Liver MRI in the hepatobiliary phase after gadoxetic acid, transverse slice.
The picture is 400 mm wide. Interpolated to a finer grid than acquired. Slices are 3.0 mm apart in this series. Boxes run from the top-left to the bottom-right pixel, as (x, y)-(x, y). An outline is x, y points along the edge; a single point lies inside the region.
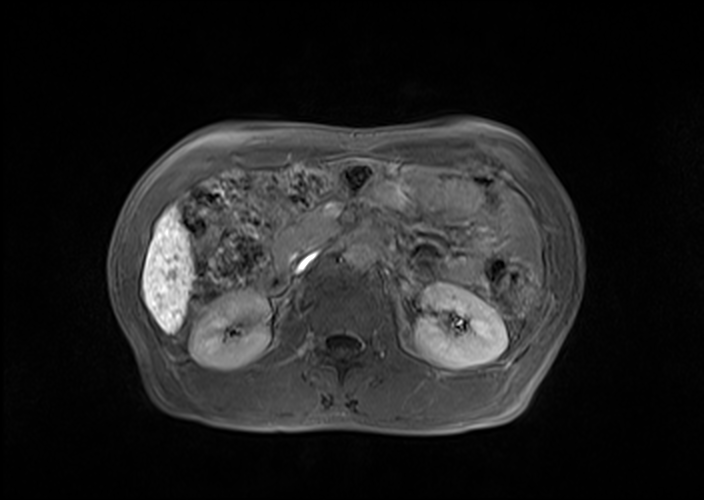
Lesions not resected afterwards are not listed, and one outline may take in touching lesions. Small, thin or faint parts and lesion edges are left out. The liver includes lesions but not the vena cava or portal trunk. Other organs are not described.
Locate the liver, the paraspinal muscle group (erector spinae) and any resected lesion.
The liver lies at outline (170, 208) (177, 210) (181, 227) (189, 236) (193, 279) (181, 323) (175, 331) (168, 333) (144, 301) (142, 270) (154, 228). Right paraspinal muscle group (erector spinae): (285, 391). The left paraspinal muscle group (erector spinae) lies at (412, 397).
No lesion that was later resected is cut by this slice.